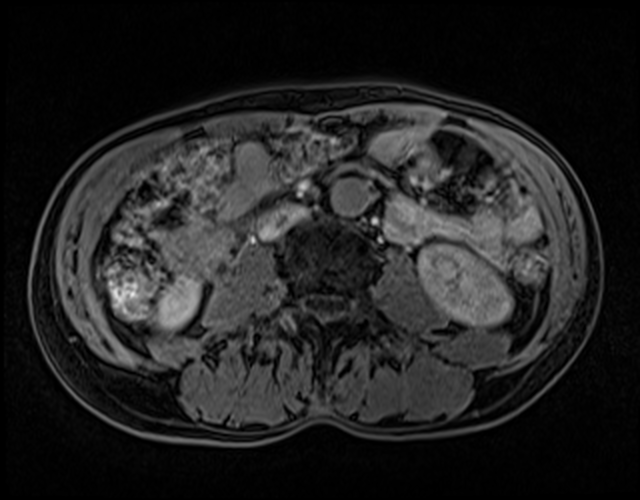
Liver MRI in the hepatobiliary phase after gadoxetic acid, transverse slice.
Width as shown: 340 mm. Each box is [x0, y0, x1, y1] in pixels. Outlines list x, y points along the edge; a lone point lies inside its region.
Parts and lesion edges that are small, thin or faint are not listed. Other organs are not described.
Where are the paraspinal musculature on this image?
The right paraspinal musculature occupies outline 284,350 291,350 294,362 302,352 311,358 313,383 297,415 234,425 231,419 204,417 180,397 178,382 186,366 207,372 233,360 251,374 268,358 275,370. Left paraspinal musculature: outline 360,348 369,354 372,378 378,370 403,376 412,364 434,356 447,360 469,372 471,397 459,411 421,417 396,411 370,421 360,417 361,409 346,415 336,395 334,362.